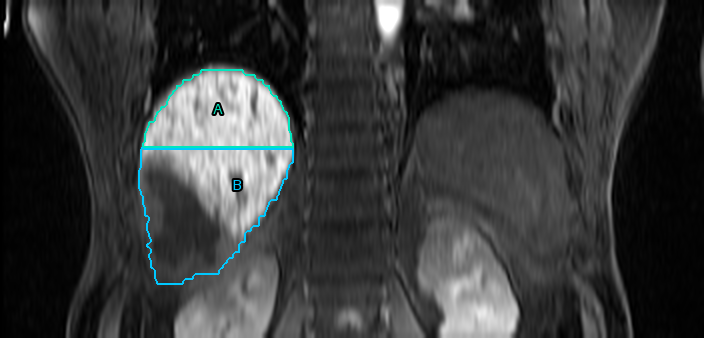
Hepatobiliary-phase MRI of the liver with Gd-EOB-DTPA, coronal reformat, with regions outlined and lettered.
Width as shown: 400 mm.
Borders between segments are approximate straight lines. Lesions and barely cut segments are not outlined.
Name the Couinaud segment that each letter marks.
A: segment VII
B: segment VI